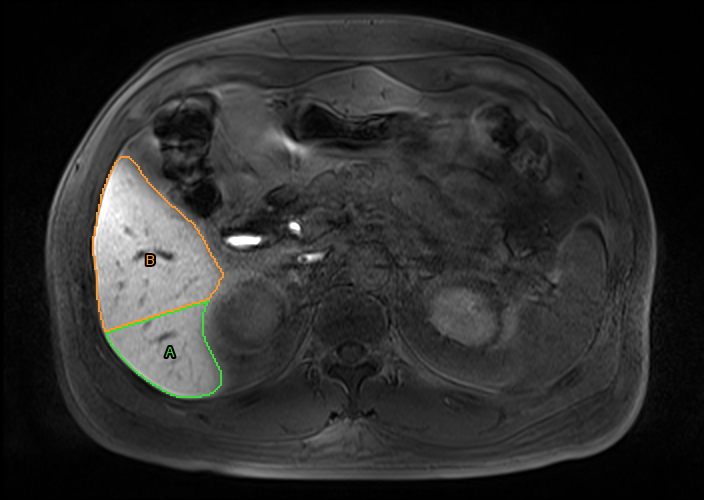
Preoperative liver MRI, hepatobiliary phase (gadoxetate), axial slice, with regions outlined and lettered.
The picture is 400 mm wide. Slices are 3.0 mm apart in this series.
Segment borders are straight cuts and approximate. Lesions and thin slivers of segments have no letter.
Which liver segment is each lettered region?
A: segment VI (right posterior section, inferior)
B: segment V (right anterior section, inferior)